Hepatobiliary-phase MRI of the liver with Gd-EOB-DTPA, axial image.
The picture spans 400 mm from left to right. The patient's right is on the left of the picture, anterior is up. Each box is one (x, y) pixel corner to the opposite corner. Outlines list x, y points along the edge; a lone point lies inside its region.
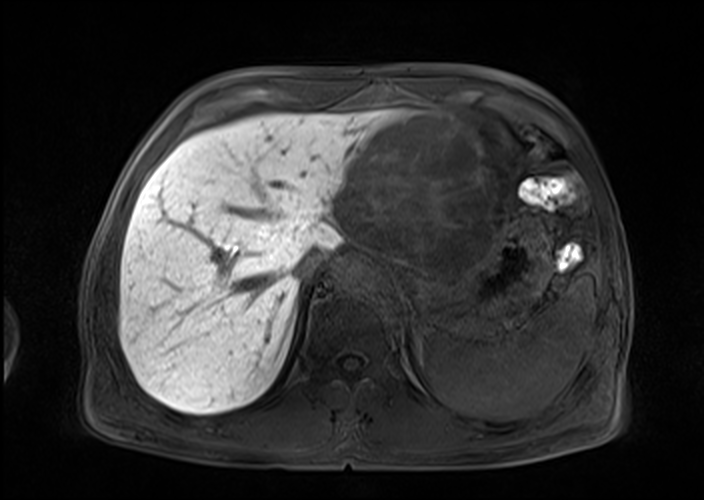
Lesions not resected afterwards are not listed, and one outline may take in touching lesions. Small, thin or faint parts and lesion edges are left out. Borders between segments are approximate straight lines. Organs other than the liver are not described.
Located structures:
- Segment I (caudate lobe): (320, 236)
- Segment II (left lateral section, superior): (409, 186)
- Segment IV (left medial section): (257, 163)
- Segment VII (right posterior section, superior): (208, 352)
- Segment VIII (right anterior section, superior): (180, 238)
- Focal liver lesion: (328, 108) to (491, 277); located in segment II; measuring 98 mm on this slice; hypointense relative to the liver